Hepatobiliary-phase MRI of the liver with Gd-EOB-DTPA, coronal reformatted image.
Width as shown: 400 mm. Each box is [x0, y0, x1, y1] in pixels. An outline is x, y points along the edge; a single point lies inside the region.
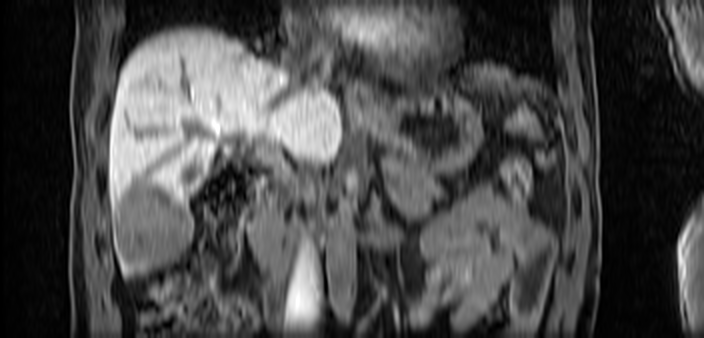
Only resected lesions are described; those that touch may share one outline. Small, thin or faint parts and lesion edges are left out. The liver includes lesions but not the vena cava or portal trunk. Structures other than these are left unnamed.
The liver is seen at outline 161,26 216,26 255,58 288,69 291,85 322,79 339,107 341,141 335,157 320,168 299,168 286,147 215,152 201,188 189,196 191,246 170,263 135,268 125,279 108,204 108,128 128,54. The focal liver lesion lies at outline 130,180 157,180 171,196 173,204 182,206 187,215 193,217 191,246 185,252 177,252 174,258 165,258 160,268 127,268 124,254 118,252 114,212 120,196 126,194, 53 mm across on this slice, hypointense relative to the liver.